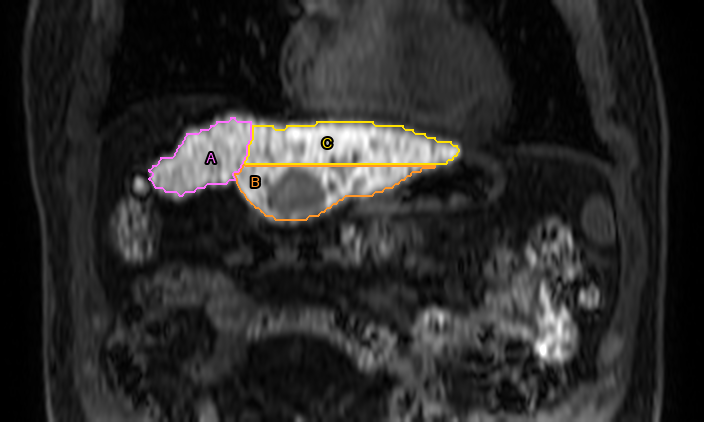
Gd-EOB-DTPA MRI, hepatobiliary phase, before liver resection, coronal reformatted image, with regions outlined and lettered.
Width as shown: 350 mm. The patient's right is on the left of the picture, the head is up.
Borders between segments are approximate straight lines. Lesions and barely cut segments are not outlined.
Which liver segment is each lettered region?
A: segment IV (left medial section)
B: segment III (left lateral section, inferior)
C: segment II (left lateral section, superior)